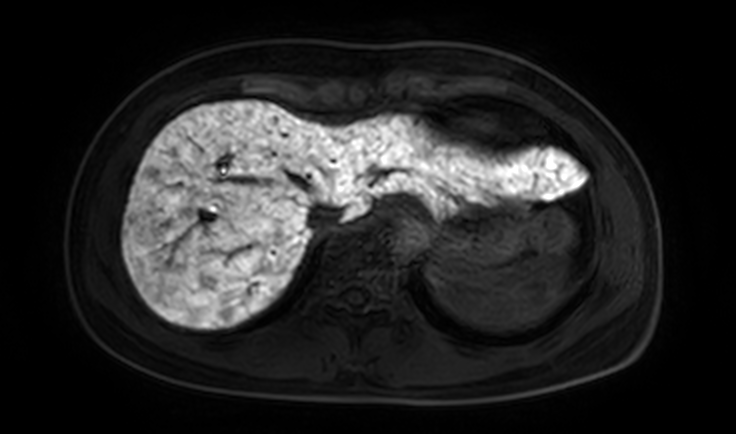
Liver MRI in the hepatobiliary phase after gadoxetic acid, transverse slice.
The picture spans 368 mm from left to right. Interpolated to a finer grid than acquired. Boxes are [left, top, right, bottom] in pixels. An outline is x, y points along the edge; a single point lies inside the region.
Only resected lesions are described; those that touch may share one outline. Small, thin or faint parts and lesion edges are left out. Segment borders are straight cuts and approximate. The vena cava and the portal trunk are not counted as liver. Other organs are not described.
The liver lies at outline 242,100 334,126 415,116 444,144 488,156 559,150 585,179 547,201 464,199 439,217 413,191 372,195 357,217 346,215 341,199 322,201 275,303 229,329 176,327 130,281 122,247 130,190 150,142 172,120 196,106. Spleen: outline 542,256 557,258 565,264 565,283 557,299 525,323 502,325 470,319 469,315 450,309 432,285 438,274 477,278 517,268. The liver lesion is seen at outline 546,212 559,212 577,224 577,241 567,251 544,255 530,241 534,222, measuring 25 mm on this slice, darker than the surrounding parenchyma.